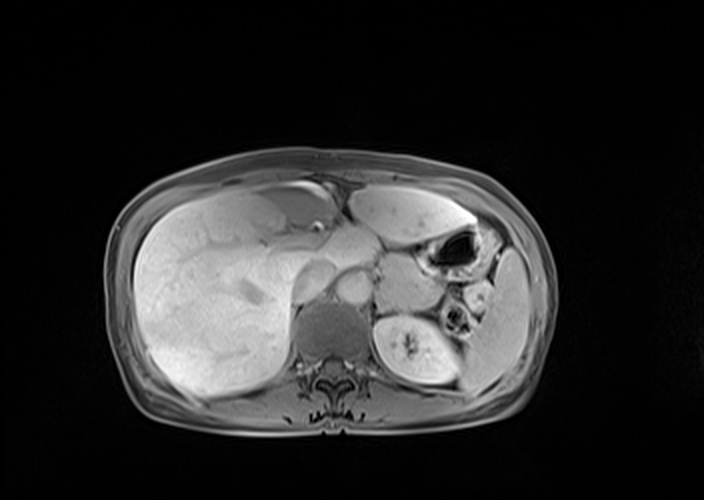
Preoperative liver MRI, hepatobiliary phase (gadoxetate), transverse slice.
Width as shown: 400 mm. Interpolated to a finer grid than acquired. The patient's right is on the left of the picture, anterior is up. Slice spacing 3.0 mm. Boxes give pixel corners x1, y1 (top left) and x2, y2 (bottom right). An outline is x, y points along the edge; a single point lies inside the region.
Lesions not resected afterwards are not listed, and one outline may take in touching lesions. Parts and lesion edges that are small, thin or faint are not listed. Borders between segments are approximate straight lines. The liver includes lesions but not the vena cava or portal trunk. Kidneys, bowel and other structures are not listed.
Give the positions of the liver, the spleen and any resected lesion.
The liver lies at outline 366,184 401,184 445,196 475,216 475,223 401,247 386,247 378,237 381,249 349,267 310,255 293,282 289,355 281,369 255,389 223,397 178,391 154,363 136,317 134,262 152,228 180,204 226,188 253,186 291,222 296,248 317,248 340,224 358,223 348,198. The spleen occupies x1=464 y1=250 x2=525 y2=387.
This slice passes through no resected lesion.